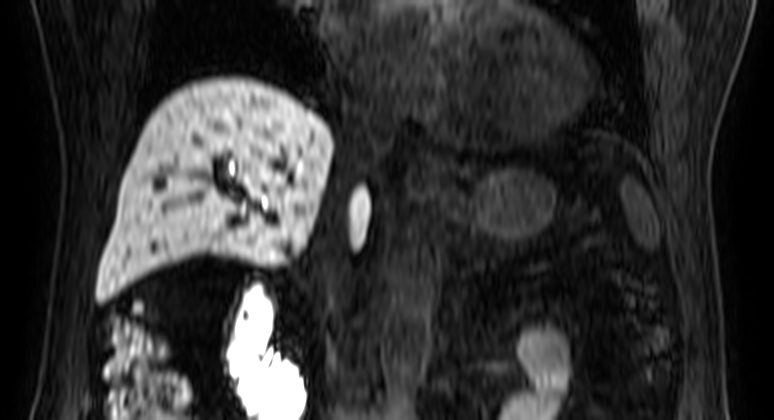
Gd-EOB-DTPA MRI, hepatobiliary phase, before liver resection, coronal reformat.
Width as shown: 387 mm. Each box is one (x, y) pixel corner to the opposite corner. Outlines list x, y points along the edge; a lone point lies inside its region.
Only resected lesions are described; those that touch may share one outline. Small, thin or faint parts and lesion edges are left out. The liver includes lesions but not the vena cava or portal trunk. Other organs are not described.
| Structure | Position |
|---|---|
| liver | outline 207,76 256,76 266,80 327,125 333,154 317,226 300,255 289,255 286,259 229,259 203,251 192,259 177,259 174,263 161,263 154,271 141,271 104,299 97,299 98,269 108,250 126,173 142,129 158,101 162,104 173,92 and outline 353,184 362,184 367,189 371,205 365,242 360,247 353,247 348,242 352,237 344,226 348,222 348,189 |
| spleen | outline 627,180 639,181 639,190 645,193 653,218 661,229 657,237 659,242 650,251 632,234 630,221 620,202 620,193 |
This slice passes through no resected lesion.